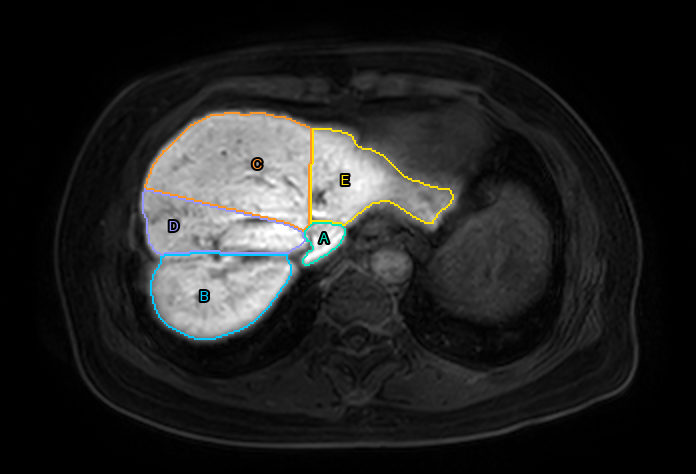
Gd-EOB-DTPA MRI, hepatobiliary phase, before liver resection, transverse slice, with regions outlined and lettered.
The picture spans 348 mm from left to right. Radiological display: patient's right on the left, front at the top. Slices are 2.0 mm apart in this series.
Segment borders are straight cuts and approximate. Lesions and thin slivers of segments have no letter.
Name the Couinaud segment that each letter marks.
A: Couinaud segment I
B: Couinaud segment VII
C: Couinaud segment IV
D: Couinaud segment VIII
E: Couinaud segment II